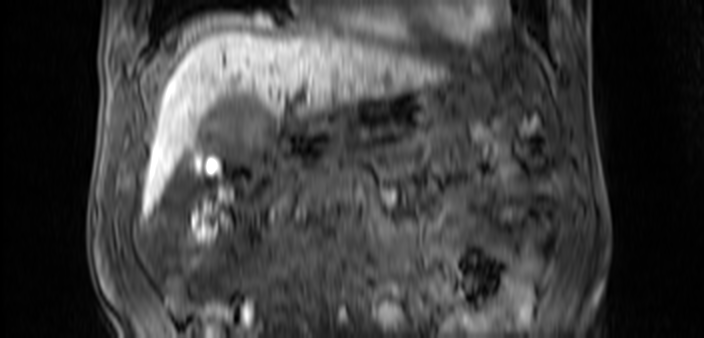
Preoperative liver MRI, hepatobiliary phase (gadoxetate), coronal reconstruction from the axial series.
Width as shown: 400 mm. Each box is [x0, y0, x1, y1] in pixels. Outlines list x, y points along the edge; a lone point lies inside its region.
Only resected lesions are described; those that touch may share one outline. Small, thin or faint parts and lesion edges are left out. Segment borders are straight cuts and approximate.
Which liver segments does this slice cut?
Segments II, III, IV and V.
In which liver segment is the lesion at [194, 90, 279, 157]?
Segment IV.
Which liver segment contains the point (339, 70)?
Segment II (left lateral section, superior).
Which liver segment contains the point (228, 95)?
Segment IV (left medial section).